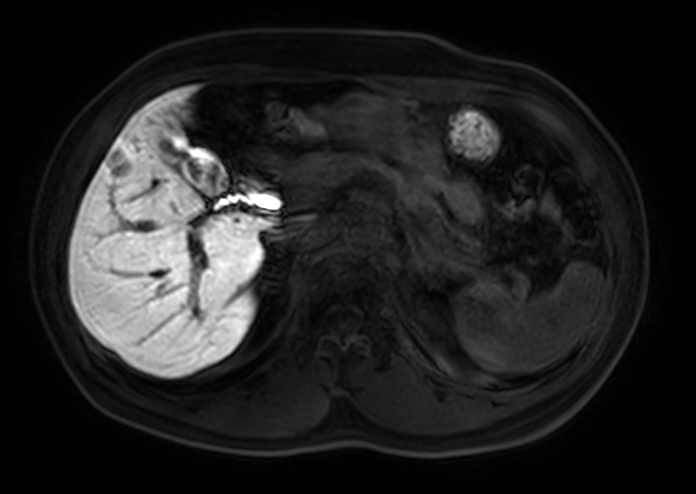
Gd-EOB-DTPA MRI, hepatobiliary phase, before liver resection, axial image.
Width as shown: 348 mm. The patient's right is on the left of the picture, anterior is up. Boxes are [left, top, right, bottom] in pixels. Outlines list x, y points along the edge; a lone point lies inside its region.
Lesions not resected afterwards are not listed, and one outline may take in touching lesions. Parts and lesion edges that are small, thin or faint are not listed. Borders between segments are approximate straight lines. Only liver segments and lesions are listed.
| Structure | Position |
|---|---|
| Couinaud segment V | outline 158,98 171,107 153,124 149,143 158,156 173,166 175,175 201,196 205,206 203,215 187,222 191,261 70,295 70,244 82,198 124,126 144,104 and outline 226,212 261,216 267,218 277,229 260,231 257,235 263,241 259,243 246,245 233,251 224,251 210,257 210,254 202,247 200,228 210,218 |
| Couinaud segment VI | outline 260,242 265,253 249,280 255,290 249,331 229,355 189,375 148,375 130,367 92,337 68,295 191,262 191,283 183,303 203,324 198,284 210,269 208,260 |
| focal liver lesion | outline 120,140 127,140 137,148 139,161 135,166 135,171 127,179 115,185 108,185 100,177 98,168 104,161 108,150; lying in Couinaud segment V; 25 mm across on this slice |